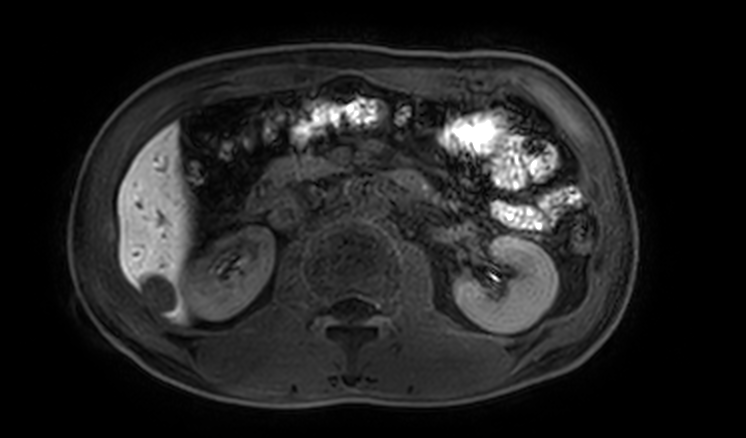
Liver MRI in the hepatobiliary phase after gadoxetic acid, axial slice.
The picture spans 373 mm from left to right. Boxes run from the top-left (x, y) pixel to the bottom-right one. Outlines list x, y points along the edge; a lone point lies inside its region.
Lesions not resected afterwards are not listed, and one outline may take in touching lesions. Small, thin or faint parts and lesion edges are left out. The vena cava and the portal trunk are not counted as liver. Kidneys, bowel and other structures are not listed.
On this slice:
- Liver: (120, 122) to (187, 325)
- Right paraspinal muscle group: (196, 326) to (345, 391)
- Left paraspinal muscle group: (356, 330) to (515, 393)
- Lesion: (140, 272) to (177, 311); longest diameter 22 mm here; darker than the surrounding parenchyma